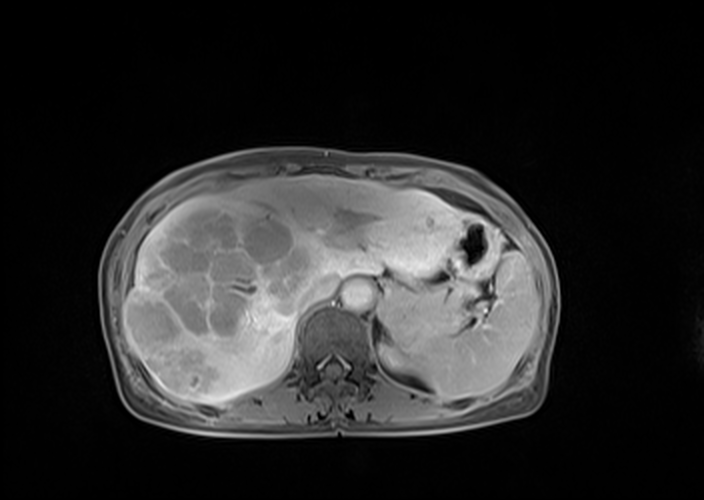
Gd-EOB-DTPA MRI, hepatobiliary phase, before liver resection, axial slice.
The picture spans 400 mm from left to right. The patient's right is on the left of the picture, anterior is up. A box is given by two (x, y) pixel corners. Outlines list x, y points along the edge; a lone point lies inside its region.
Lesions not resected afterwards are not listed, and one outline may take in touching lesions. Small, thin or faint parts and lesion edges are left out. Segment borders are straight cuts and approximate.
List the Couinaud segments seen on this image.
S1, S3, S4, S7 and S8.
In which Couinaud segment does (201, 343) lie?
S7.
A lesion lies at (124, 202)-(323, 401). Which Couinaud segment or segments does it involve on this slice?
S7 and S8.
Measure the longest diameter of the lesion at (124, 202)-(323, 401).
About 120 mm.
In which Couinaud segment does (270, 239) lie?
S8.
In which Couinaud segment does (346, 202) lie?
S4.
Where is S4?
Outline (316, 176) (373, 182) (361, 247) (359, 253) (349, 259) (338, 257).
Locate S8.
Outline (300, 176) (315, 176) (339, 259) (335, 260) (325, 279) (297, 300) (297, 311) (136, 257) (146, 234) (174, 206) (188, 198) (202, 192) (223, 192) (254, 180).